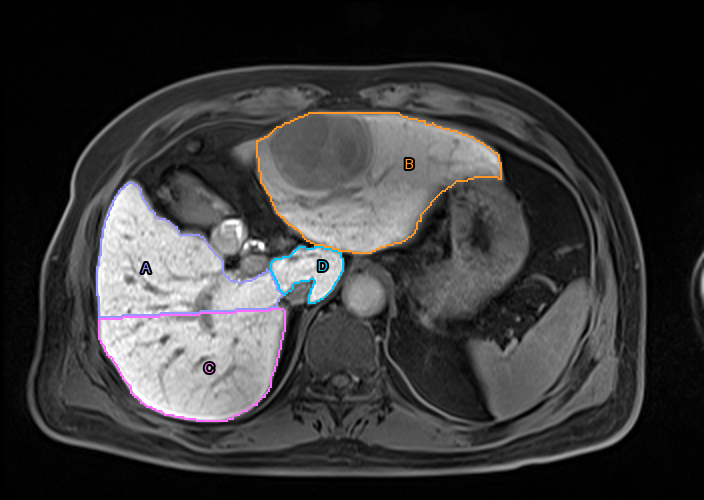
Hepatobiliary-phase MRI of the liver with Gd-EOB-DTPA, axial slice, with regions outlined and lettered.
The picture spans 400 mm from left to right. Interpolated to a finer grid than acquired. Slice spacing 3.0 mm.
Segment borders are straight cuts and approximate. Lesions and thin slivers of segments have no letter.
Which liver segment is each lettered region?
A: segment V
B: segment III
C: segment VI
D: segment I